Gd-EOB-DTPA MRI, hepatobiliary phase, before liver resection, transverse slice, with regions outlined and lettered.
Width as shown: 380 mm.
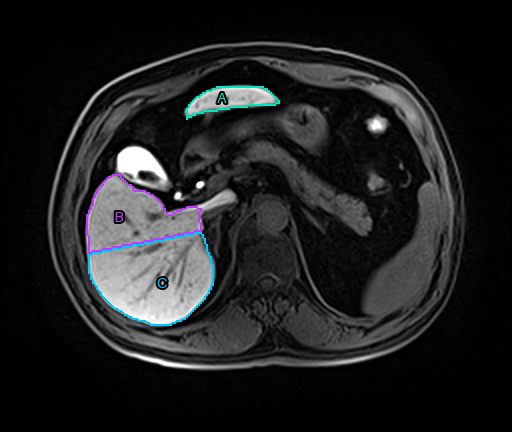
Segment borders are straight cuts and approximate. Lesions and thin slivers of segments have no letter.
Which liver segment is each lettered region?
A: Couinaud segment III
B: Couinaud segment V
C: Couinaud segment VI